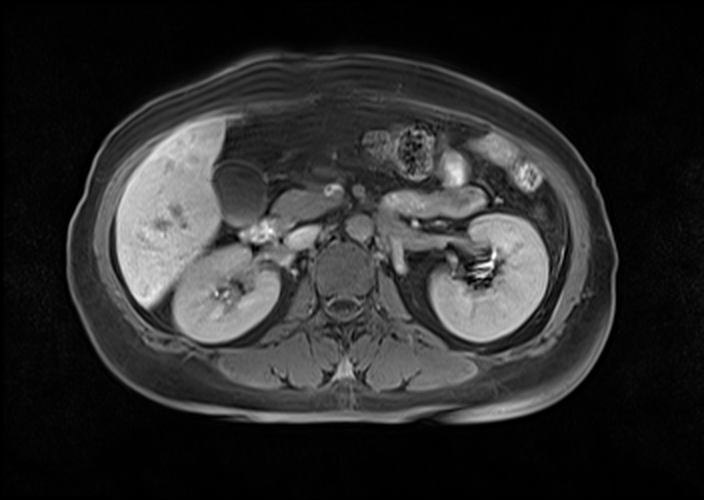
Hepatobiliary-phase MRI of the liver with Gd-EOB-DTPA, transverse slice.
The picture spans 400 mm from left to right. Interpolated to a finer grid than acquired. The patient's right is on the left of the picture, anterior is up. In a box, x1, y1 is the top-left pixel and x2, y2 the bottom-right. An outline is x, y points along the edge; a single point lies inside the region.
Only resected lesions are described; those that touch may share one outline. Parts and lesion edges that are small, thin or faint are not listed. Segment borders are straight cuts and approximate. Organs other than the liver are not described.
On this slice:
- Segment IV: outline 218,112 245,112 237,119 225,122 225,139 223,143 220,141 214,126 206,117 206,114 217,114
- Segment V: outline 200,116 207,118 223,146 211,168 211,187 223,216 221,227 209,247 175,285 130,289 116,253 116,218 128,180 158,142 178,126
- Segment VI: outline 166,286 173,286 173,287 171,288 171,291 157,305 154,305 153,307 144,307 134,297 134,294 130,291 130,290 141,290 142,288 165,288
No lesion that was later resected is cut by this slice.